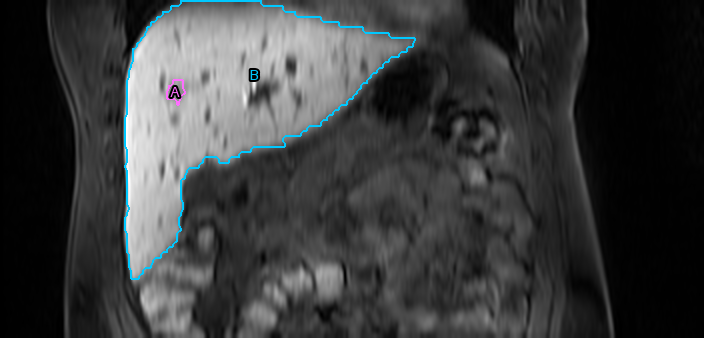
Liver MRI in the hepatobiliary phase after gadoxetic acid, coronal reformatted image, with lettered outlines.
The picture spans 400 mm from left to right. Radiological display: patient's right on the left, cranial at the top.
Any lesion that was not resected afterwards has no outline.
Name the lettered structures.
A: hepatic lesion (later resected)
B: liver